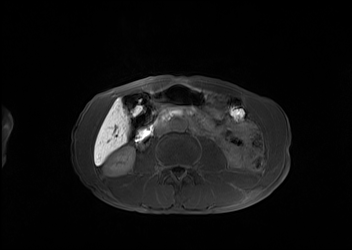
Preoperative liver MRI, hepatobiliary phase (gadoxetate), transverse slice.
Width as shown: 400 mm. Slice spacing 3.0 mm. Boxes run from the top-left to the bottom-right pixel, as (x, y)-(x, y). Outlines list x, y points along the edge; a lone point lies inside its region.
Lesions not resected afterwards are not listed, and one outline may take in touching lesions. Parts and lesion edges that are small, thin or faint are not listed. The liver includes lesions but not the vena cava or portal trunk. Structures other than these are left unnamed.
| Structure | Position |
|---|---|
| liver | outline (118, 98) (120, 100) (122, 109) (128, 121) (127, 140) (108, 154) (100, 164) (96, 164) (94, 160) (96, 137) (108, 111) |
| right paraspinal muscle group | (156, 196) |
| left paraspinal muscle group | outline (205, 178) (220, 178) (223, 182) (238, 190) (241, 190) (242, 195) (234, 203) (212, 203) (204, 207) (187, 208) (184, 204) (185, 200) (182, 194) (183, 188) (185, 186) (200, 186) |
No resected lesion lies on this slice.